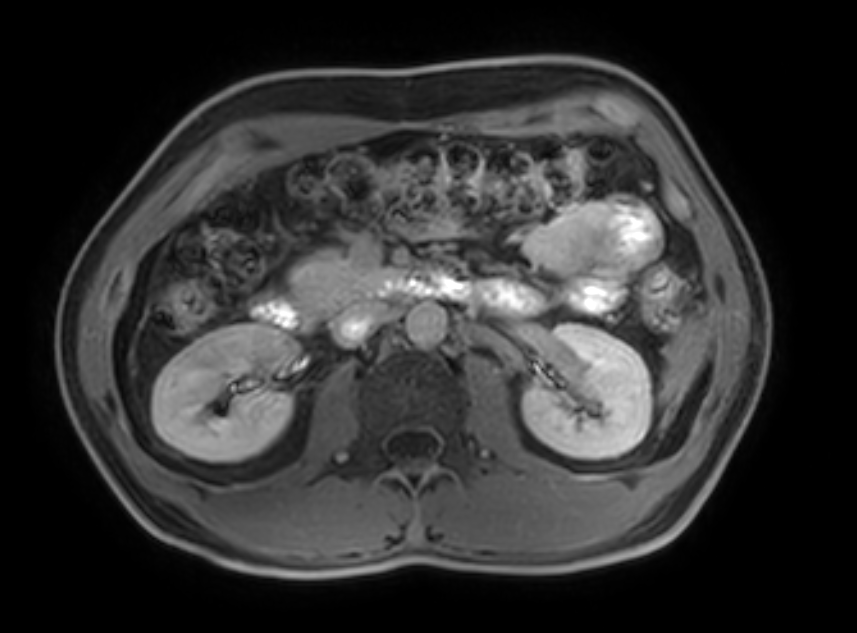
Gadoxetic acid (Gd-EOB-DTPA) enhanced liver MRI, hepatobiliary phase, axial slice.
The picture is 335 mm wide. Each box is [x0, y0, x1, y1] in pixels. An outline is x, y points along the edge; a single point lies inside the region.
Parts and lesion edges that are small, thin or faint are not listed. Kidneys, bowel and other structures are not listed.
Spleen: [664, 316, 708, 392]. The right paraspinal musculature is seen at (338, 515). The left paraspinal musculature is seen at [421, 464, 634, 550].